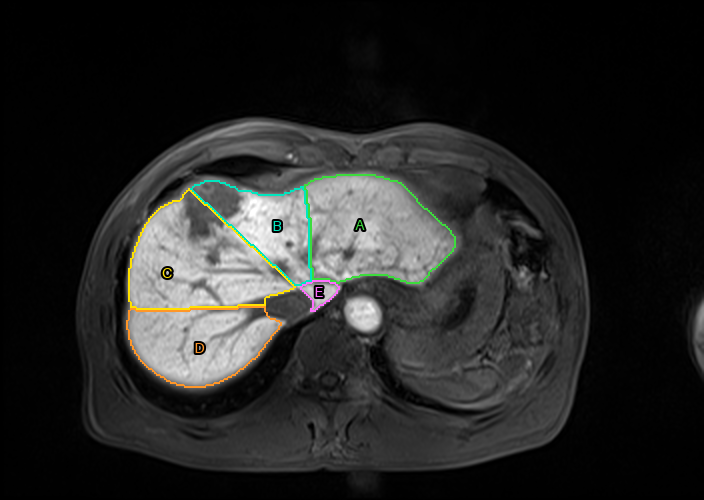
Hepatobiliary-phase MRI of the liver with Gd-EOB-DTPA, axial image, with regions outlined and lettered.
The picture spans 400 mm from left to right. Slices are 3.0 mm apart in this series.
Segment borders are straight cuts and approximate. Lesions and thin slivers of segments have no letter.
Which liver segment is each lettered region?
A: segment II
B: segment IV
C: segment VIII
D: segment VII
E: segment I